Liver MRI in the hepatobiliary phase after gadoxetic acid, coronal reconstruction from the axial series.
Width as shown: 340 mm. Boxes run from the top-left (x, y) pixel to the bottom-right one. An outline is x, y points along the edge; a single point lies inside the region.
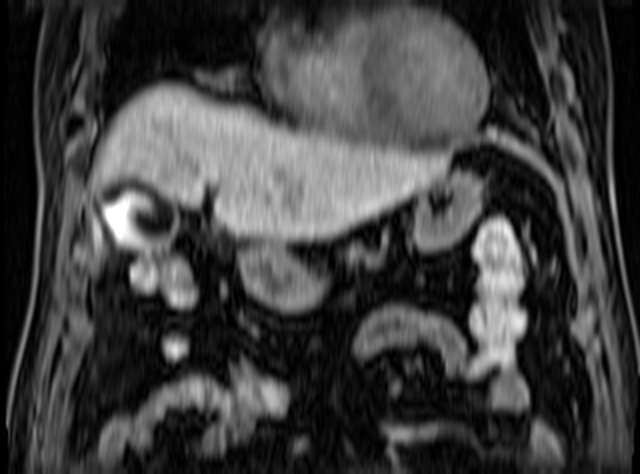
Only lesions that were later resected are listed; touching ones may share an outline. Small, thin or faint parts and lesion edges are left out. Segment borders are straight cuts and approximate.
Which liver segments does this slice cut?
Segments II, III and IV.
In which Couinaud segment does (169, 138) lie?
Segment IV.
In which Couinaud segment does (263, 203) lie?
Segment III.
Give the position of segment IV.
Outline 157,86 182,86 207,105 232,105 271,126 254,164 226,190 211,197 209,183 200,203 173,203 140,177 102,176 102,153 120,113.